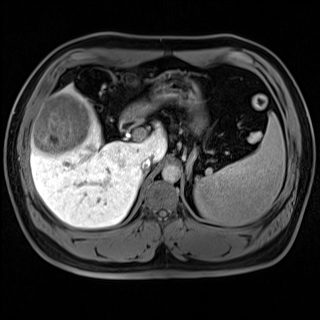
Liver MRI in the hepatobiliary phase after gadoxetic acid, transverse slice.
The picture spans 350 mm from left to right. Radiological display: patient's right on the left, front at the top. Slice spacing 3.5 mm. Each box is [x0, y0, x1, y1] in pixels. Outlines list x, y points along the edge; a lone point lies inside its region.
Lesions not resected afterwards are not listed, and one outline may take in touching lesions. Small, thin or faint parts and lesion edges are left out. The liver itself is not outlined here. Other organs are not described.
The spleen is seen at outline 270,112 275,117 282,141 283,174 275,197 261,214 243,224 226,225 211,219 198,207 194,196 196,186 205,177 213,176 229,165 253,156 266,137. Hepatic lesion: [33, 92, 92, 156], measuring 74 mm on this slice.